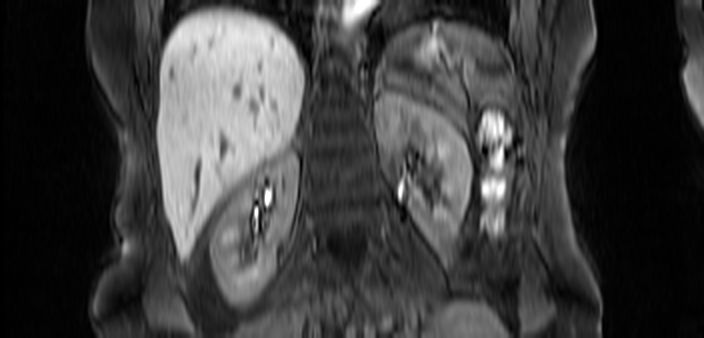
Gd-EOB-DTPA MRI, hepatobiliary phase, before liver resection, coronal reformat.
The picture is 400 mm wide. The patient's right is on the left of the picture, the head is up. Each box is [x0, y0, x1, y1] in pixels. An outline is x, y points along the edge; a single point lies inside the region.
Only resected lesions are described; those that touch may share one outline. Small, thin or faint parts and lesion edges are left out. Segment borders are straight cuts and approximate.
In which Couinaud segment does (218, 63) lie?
Segment 7.
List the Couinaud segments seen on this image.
Segments 5, 6 and 7.
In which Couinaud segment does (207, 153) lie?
Segment 6.